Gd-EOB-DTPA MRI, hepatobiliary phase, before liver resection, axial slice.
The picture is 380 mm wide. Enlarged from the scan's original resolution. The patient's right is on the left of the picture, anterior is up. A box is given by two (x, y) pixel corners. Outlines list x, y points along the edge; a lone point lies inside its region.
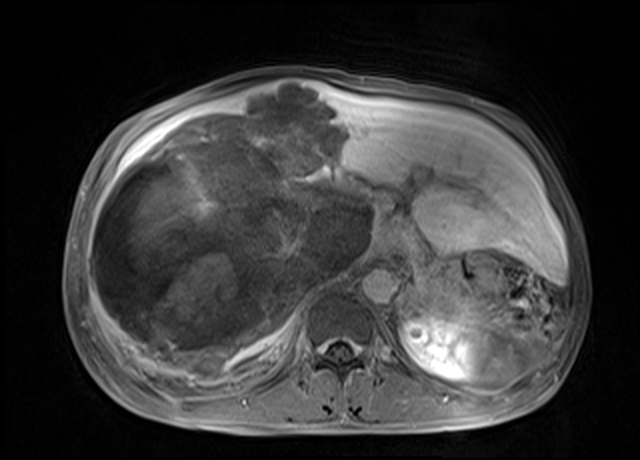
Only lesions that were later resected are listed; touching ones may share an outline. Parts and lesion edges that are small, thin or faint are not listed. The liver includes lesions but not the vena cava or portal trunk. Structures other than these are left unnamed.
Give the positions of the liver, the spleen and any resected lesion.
The liver lies at outline (286, 78) (459, 108) (509, 134) (533, 162) (557, 214) (563, 285) (495, 245) (436, 247) (412, 215) (411, 227) (425, 244) (419, 257) (406, 263) (380, 253) (360, 265) (322, 289) (267, 349) (215, 383) (128, 365) (102, 337) (86, 293) (86, 252) (104, 184) (146, 128). The spleen occupies outline (494, 330) (505, 330) (516, 340) (533, 334) (547, 344) (547, 351) (519, 377) (499, 385) (480, 385) (480, 358) (488, 332). Hepatic lesion: box (88, 80)-(375, 383), longest diameter 189 mm here, hypointense to the surrounding liver.